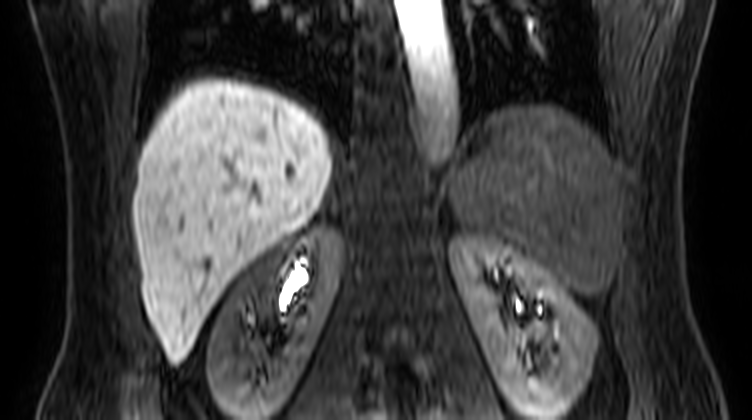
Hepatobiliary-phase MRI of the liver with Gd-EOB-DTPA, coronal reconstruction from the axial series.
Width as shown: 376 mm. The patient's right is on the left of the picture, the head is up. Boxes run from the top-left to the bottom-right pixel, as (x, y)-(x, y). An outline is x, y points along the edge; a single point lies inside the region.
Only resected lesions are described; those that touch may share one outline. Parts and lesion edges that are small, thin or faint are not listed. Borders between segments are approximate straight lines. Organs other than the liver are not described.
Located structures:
- Segment VI (right posterior section, inferior): (195, 230)
- Segment VII (right posterior section, superior): (215, 126)